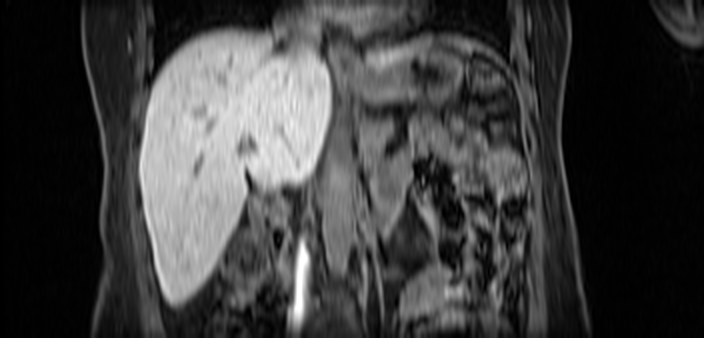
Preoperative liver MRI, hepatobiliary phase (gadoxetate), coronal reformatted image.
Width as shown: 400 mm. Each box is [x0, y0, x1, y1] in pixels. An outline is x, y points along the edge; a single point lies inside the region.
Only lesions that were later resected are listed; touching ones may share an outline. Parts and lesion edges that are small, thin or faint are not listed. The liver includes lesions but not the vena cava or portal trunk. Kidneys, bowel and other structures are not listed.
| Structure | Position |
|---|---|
| liver | [138, 32, 331, 310] |
This slice passes through no resected lesion.